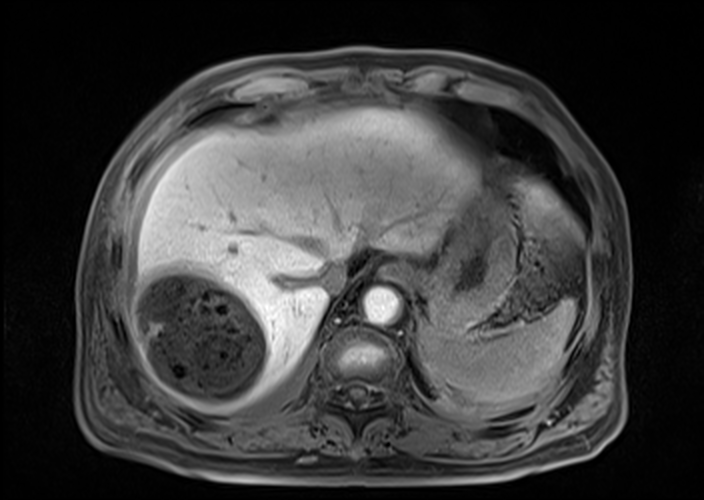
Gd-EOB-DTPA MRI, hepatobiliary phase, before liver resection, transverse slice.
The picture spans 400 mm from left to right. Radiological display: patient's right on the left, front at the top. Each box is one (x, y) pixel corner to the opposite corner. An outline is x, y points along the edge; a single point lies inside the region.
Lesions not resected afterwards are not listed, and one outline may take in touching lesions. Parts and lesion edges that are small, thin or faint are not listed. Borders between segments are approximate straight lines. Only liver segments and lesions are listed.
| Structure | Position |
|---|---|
| segment II | (425, 181) |
| segment IV | (318, 181) |
| segment VII | (218, 346) |
| segment VIII | (190, 234) |
| lesion | (134, 272) to (269, 407); lying in segment VII; longest diameter 88 mm here; hypointense to the surrounding liver |